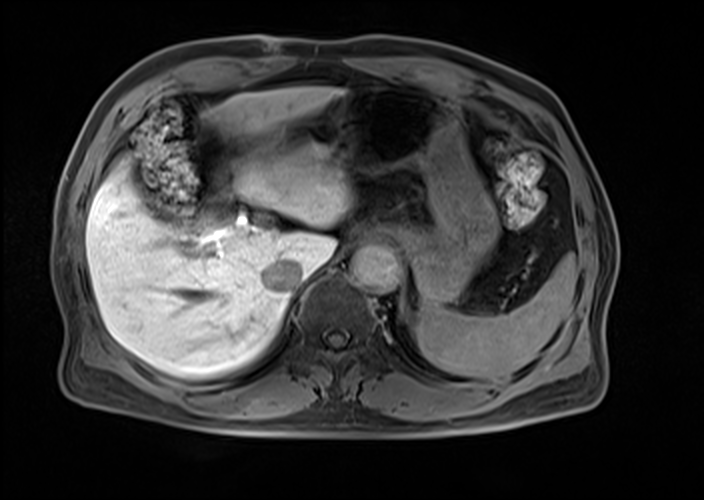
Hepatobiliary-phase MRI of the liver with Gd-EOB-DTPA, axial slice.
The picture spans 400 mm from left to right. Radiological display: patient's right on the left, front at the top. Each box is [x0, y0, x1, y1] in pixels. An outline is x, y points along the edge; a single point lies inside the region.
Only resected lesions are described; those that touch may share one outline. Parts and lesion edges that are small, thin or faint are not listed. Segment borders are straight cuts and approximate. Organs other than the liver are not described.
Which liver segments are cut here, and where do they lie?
Segment I (caudate lobe) occupies outline 292,232 313,232 337,240 331,257 307,279 302,279 299,261 280,259 270,265 258,245 262,234. Segment III (left lateral section, inferior) occupies outline 288,86 345,88 345,95 292,123 283,138 284,150 323,144 353,188 355,207 323,231 271,207 244,203 232,175 232,162 240,157 238,142 204,117 204,110 232,94. Segment V (right anterior section, inferior): outline 110,174 125,174 143,209 192,260 215,256 218,244 232,232 261,234 257,245 269,264 261,276 263,287 102,313 88,271 86,220 98,190. Segment VI (right posterior section, inferior): outline 258,288 291,292 281,329 269,349 253,363 215,379 176,379 162,373 126,351 102,321 102,314 114,310 137,310.
This slice passes through no resected lesion.